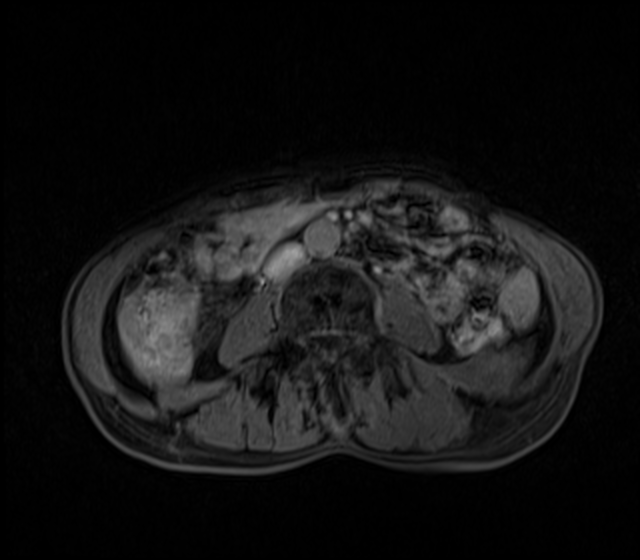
Gd-EOB-DTPA MRI, hepatobiliary phase, before liver resection, transverse slice.
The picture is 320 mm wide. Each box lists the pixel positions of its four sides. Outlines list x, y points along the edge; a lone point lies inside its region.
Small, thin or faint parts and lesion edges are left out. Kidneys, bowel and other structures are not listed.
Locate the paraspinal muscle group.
Right paraspinal muscle group: outline (282, 382) (291, 384) (301, 402) (303, 427) (317, 432) (313, 443) (289, 449) (247, 445) (230, 449) (188, 433) (190, 418) (244, 392) (267, 400) (271, 422). The left paraspinal muscle group is seen at outline (374, 380) (381, 382) (383, 399) (388, 404) (414, 392) (447, 404) (469, 418) (463, 435) (429, 449) (424, 449) (419, 439) (407, 447) (384, 447) (366, 441) (358, 433) (364, 416) (356, 407) (354, 394) (363, 392).